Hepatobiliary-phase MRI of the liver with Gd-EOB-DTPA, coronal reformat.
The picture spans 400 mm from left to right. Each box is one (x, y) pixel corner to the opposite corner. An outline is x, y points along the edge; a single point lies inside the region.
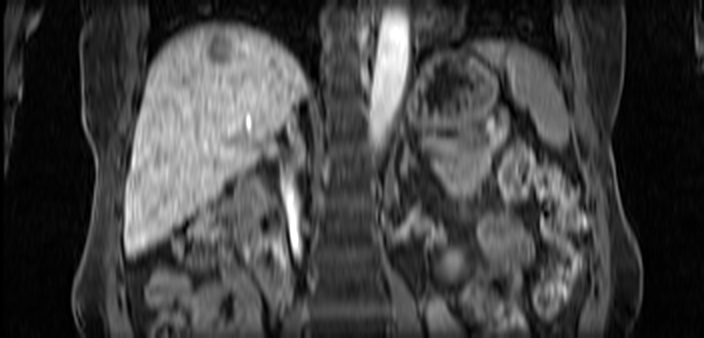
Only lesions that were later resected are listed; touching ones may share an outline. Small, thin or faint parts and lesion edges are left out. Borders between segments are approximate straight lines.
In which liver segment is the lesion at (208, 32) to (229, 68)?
Segment VIII, extending into segment VII.
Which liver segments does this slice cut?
Segments V, VI, VII and VIII.
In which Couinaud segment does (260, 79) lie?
Segment VII (right posterior section, superior).